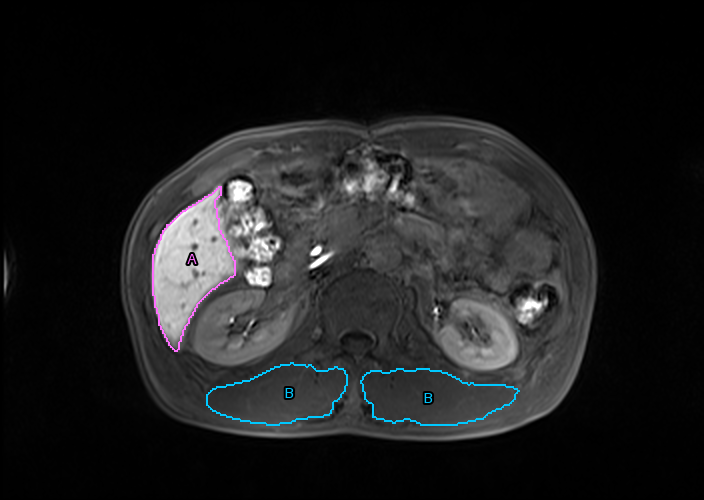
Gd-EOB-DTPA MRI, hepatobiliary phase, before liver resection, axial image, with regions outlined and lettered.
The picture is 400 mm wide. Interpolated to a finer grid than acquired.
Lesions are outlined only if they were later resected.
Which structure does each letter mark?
A: liver
B: paraspinal muscle group